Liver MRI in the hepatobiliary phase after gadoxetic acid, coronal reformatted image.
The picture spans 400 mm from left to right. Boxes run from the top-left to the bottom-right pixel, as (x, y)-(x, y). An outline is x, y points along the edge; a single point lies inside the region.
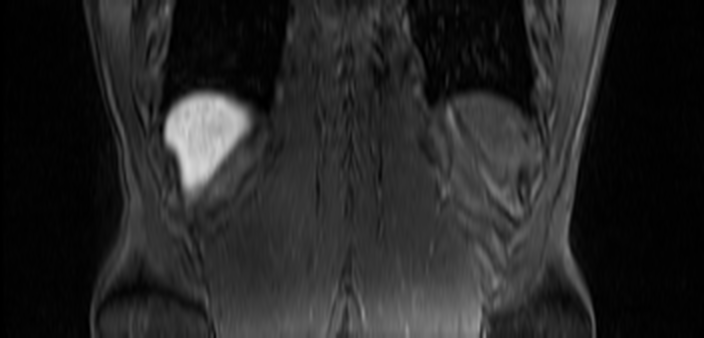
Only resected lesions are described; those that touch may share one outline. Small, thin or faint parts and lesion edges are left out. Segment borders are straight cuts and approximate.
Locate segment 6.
Outline (165, 137) (236, 137) (237, 141) (223, 154) (223, 162) (211, 170) (204, 184) (183, 189) (184, 170) (178, 162) (180, 154) (164, 141).
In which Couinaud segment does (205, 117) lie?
Segment 7.
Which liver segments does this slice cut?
Segments 6 and 7.